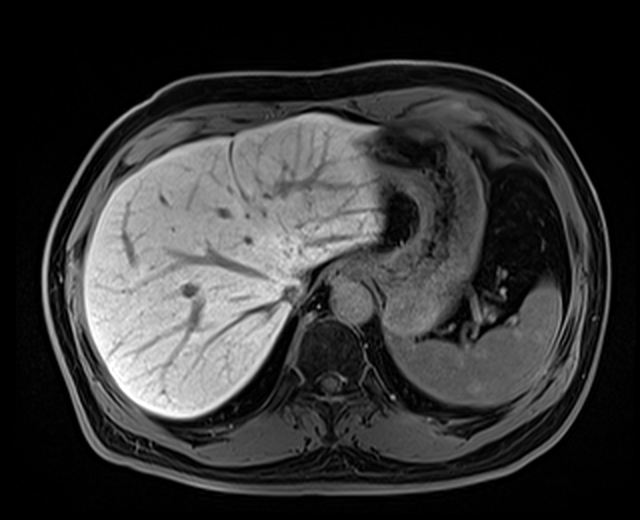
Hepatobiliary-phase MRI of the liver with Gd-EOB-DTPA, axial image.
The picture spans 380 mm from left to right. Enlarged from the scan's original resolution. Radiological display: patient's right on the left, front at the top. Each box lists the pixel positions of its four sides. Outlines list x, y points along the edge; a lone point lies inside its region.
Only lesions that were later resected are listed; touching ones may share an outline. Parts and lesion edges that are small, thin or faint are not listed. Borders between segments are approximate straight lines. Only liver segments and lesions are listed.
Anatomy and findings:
- Segment II (left lateral section, superior): (318, 186)
- Segment IV (left medial section): (204, 190)
- Segment VII (right posterior section, superior): (186, 371)
- Segment VIII (right anterior section, superior): (141, 278)
No resected lesion lies on this slice.